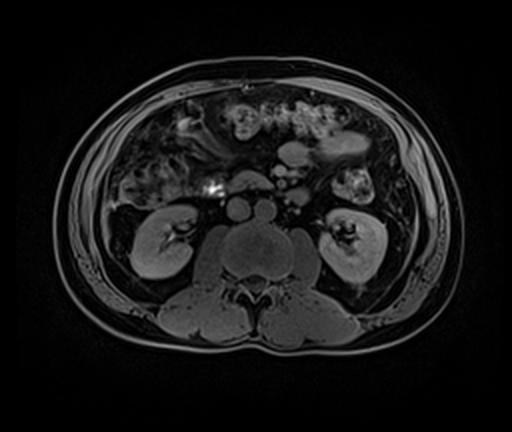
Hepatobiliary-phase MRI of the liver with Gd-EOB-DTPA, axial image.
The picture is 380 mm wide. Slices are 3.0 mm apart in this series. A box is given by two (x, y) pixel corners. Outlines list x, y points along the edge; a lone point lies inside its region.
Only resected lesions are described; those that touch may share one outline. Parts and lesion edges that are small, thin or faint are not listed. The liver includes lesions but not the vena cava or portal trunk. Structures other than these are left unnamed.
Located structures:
- Liver: (106, 237)
- Right back muscle group (paraspinal): outline (206, 300) (223, 300) (243, 308) (247, 312) (249, 333) (234, 335) (227, 341) (214, 341) (206, 339) (199, 331) (194, 331) (187, 339) (182, 339) (160, 327) (160, 312) (185, 310)
- Left back muscle group (paraspinal): outline (284, 302) (303, 302) (310, 308) (324, 312) (355, 316) (357, 333) (345, 343) (324, 343) (326, 340) (323, 337) (304, 337) (295, 345) (276, 345) (266, 337) (262, 329) (262, 318) (264, 310) (270, 306) (279, 308)
This slice passes through no resected lesion.